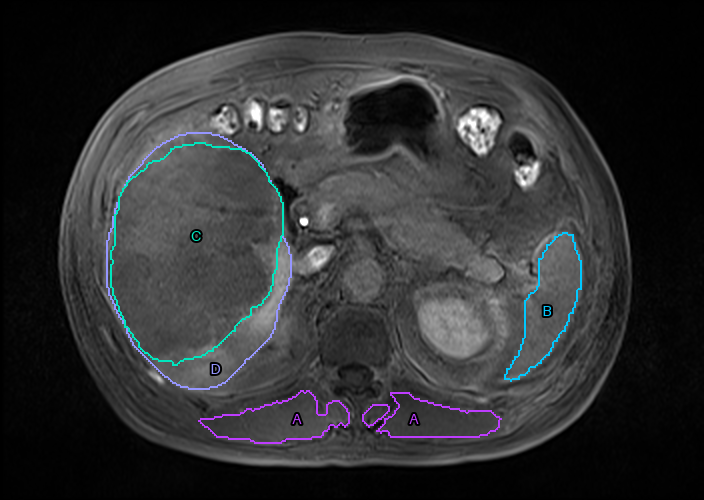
Liver MRI in the hepatobiliary phase after gadoxetic acid, axial slice, with regions outlined and lettered.
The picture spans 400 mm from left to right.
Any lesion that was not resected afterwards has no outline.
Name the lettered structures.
A: paraspinal musculature
B: spleen
C: liver lesion (later resected)
D: liver